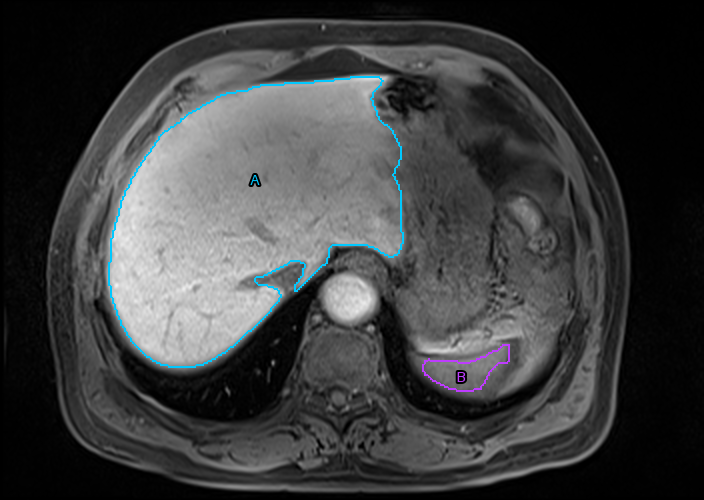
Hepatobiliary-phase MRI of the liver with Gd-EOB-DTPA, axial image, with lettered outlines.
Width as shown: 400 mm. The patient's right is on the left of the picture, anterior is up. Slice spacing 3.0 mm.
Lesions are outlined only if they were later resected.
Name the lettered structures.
A: liver
B: spleen